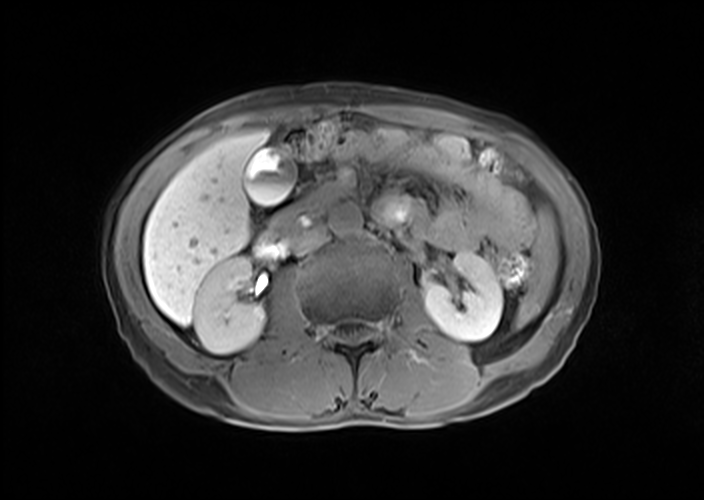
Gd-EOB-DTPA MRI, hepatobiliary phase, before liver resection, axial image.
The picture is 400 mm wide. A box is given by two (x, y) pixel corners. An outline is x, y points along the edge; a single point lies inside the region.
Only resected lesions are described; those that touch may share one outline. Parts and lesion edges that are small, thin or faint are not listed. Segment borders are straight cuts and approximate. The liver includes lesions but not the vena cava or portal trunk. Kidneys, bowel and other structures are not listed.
The liver lies at outline (254, 130) (269, 130) (269, 137) (253, 150) (241, 170) (241, 191) (249, 212) (251, 239) (243, 249) (209, 268) (195, 292) (191, 323) (176, 323) (156, 305) (144, 275) (144, 232) (150, 210) (174, 176) (196, 154). Spleen: outline (544, 206) (551, 210) (555, 230) (555, 265) (551, 285) (545, 303) (533, 314) (531, 321) (521, 329) (516, 329) (514, 324) (518, 312) (522, 309) (528, 292) (540, 279) (540, 238). The right paraspinal musculature lies at outline (322, 354) (337, 354) (345, 358) (349, 366) (349, 387) (335, 396) (331, 407) (303, 413) (266, 411) (248, 407) (232, 389) (230, 372) (238, 364). The left paraspinal musculature is seen at outline (396, 350) (469, 366) (477, 374) (473, 395) (453, 407) (425, 411) (374, 403) (376, 394) (362, 387) (362, 362) (378, 352) (389, 354).
This slice passes through no resected lesion.